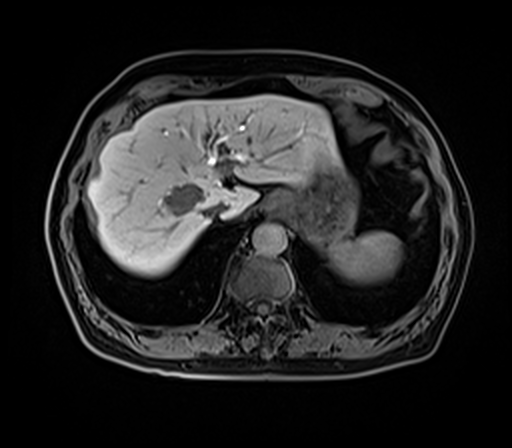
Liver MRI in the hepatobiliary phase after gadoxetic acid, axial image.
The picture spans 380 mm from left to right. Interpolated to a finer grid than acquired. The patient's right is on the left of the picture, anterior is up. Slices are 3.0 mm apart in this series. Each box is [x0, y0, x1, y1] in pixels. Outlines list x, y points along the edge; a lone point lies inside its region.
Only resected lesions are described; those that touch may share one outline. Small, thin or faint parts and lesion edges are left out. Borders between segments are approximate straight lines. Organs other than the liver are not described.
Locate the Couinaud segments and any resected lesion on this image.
Segment I is seen at (237, 199). Segment II: (271, 138). Segment IV lies at (180, 127). Segment VII lies at (150, 243). Segment VIII lies at (137, 174). The hepatic lesion is seen at [164, 184, 205, 215], lying in segment VIII, measuring 32 mm on this slice, darker than the surrounding parenchyma.